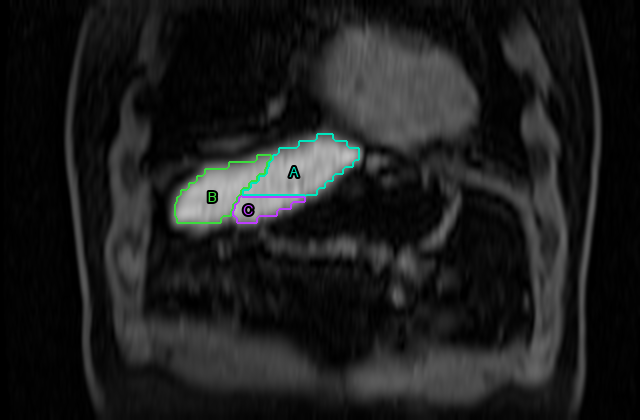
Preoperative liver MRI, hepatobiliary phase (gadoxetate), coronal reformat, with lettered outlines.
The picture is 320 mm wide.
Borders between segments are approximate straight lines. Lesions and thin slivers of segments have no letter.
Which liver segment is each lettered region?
A: Couinaud segment II
B: Couinaud segment IV
C: Couinaud segment III